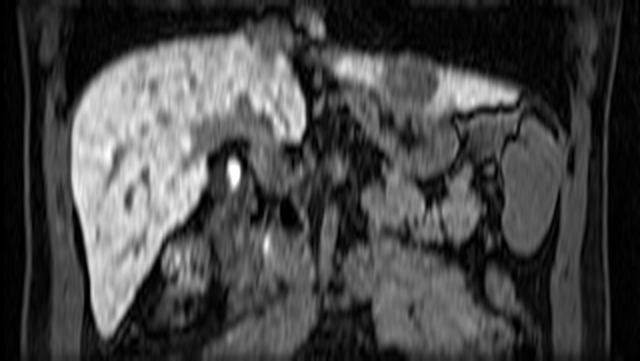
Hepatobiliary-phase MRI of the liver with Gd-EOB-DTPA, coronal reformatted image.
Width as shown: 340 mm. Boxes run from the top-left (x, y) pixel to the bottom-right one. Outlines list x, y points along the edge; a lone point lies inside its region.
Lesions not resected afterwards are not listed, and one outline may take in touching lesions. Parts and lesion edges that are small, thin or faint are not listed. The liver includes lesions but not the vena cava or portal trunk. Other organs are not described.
The liver occupies outline 185,34 242,34 261,46 259,60 270,78 279,62 288,62 303,91 307,122 300,140 283,140 252,106 231,117 199,117 191,125 189,133 203,148 205,184 189,212 163,232 105,337 94,314 88,249 72,190 76,114 92,80 119,56 and outline 349,51 357,56 420,56 435,68 460,68 463,73 476,73 479,79 502,79 515,94 512,101 463,106 460,112 427,112 424,106 420,112 391,112 382,105 384,97 368,84 334,71 336,57. Spleen: outline 525,118 538,118 543,128 551,131 555,145 561,148 561,173 549,204 543,235 528,253 521,253 518,247 510,246 506,235 504,159 508,148 520,139. The liver lesion occupies outline 389,56 420,56 431,68 441,69 437,94 432,101 425,102 420,112 391,112 388,106 382,105 386,91 380,80, 37 mm across on this slice, hypointense to the surrounding liver.